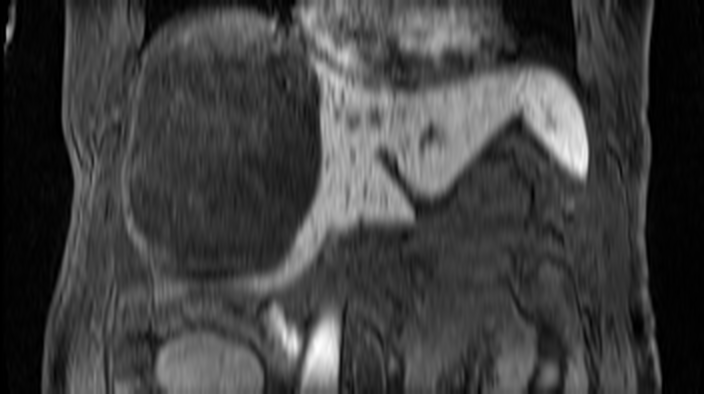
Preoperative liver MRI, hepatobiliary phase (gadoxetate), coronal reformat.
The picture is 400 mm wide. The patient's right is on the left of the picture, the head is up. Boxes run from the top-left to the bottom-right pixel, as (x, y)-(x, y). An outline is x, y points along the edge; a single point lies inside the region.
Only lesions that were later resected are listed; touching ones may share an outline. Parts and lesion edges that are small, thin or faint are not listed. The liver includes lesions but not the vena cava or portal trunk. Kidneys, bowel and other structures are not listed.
Anatomy and findings:
- Liver: outline (191, 6) (268, 12) (311, 62) (362, 80) (367, 92) (548, 68) (575, 93) (587, 177) (571, 178) (513, 110) (442, 196) (407, 190) (392, 155) (377, 155) (411, 204) (412, 227) (329, 227) (315, 263) (260, 301) (155, 301) (124, 220) (120, 173) (144, 50)
- Focal liver lesion: outline (189, 31) (276, 31) (269, 47) (298, 49) (321, 81) (319, 201) (291, 257) (272, 276) (251, 278) (249, 287) (260, 301) (175, 301) (172, 294) (159, 294) (130, 232) (124, 155) (142, 69) (147, 55); measuring 164 mm on this slice; hypointense relative to the liver